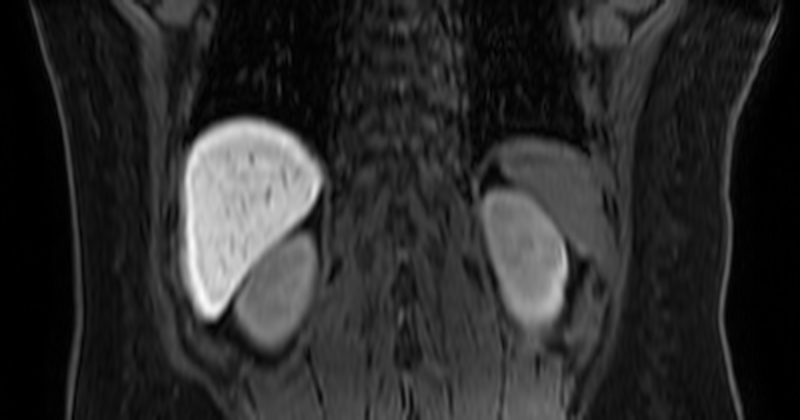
Preoperative liver MRI, hepatobiliary phase (gadoxetate), coronal reformat.
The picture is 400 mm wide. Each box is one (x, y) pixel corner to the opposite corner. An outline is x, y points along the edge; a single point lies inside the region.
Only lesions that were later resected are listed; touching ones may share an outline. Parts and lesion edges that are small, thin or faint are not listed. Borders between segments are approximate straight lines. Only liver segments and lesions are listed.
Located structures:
- Couinaud segment VI: (233, 215)
- Couinaud segment VII: (244, 144)
This slice passes through no resected lesion.